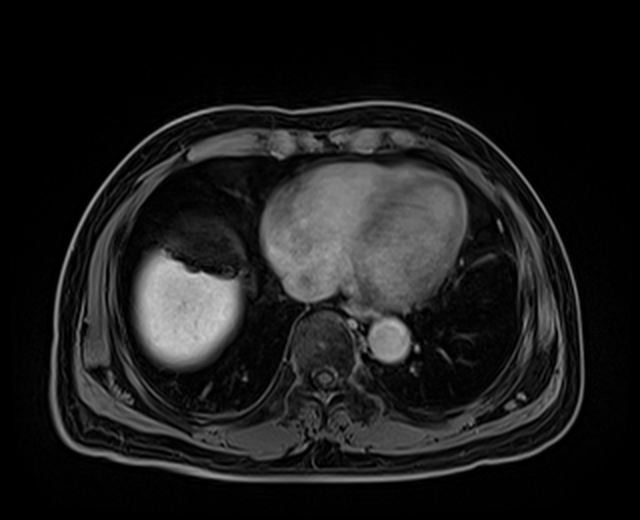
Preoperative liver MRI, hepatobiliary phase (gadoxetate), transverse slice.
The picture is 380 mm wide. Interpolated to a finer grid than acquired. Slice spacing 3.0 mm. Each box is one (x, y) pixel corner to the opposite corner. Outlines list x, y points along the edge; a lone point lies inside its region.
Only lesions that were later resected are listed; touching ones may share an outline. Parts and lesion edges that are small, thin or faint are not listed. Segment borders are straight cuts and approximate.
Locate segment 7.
Outline 230,284 235,286 237,298 233,325 205,357 191,363 170,363 160,359 146,345 140,331 138,310.
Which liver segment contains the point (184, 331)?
Segment 7.
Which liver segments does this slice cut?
Segments 7 and 8.